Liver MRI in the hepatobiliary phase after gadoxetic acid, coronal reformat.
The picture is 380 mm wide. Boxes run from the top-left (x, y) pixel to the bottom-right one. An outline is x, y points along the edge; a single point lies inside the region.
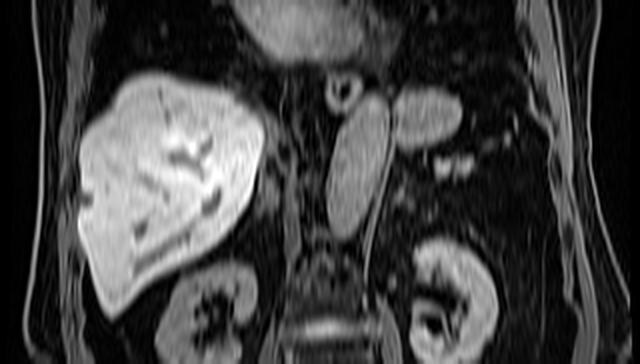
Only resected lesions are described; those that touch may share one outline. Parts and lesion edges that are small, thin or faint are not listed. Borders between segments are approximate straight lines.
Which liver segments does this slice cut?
Segments V and VIII.
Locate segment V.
Outline 80,167 253,167 255,175 243,210 222,242 194,262 173,267 166,277 147,282 123,309 121,317 106,317 86,249 80,241.
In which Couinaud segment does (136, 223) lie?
Segment V.